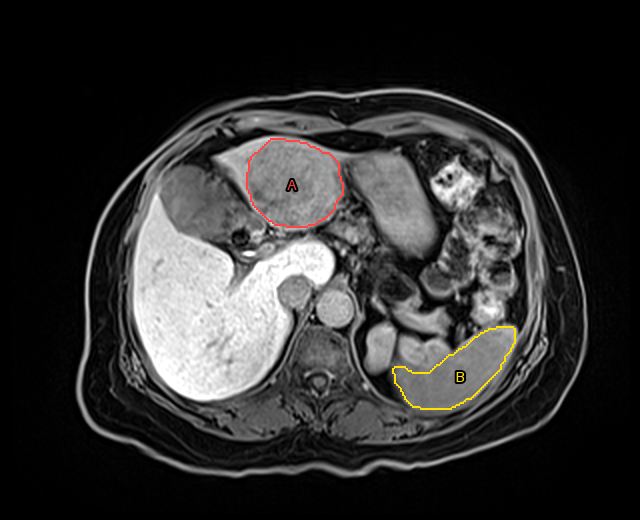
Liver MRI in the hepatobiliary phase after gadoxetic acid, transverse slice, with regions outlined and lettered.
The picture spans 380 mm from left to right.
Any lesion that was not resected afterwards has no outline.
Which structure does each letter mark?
A: hepatic lesion (later resected)
B: spleen